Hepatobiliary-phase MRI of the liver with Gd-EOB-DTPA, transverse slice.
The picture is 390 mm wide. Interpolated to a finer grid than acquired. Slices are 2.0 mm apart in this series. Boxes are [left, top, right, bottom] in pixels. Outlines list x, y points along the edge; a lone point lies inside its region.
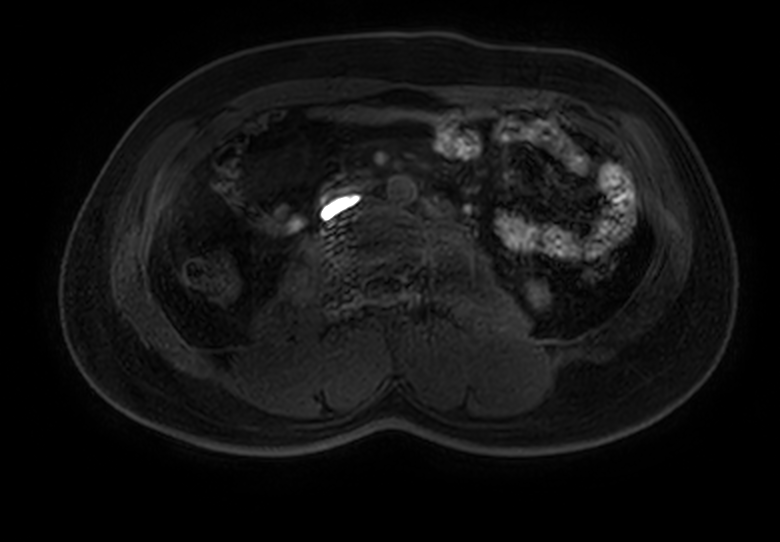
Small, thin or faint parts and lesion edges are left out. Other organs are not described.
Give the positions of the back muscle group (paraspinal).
The right back muscle group (paraspinal) lies at outline 374,318 381,318 389,348 389,367 379,389 355,407 331,413 282,413 258,403 238,385 238,372 244,360 276,340 306,328 326,332 355,328 362,320. Left back muscle group (paraspinal): outline 432,316 441,316 486,338 499,338 545,352 549,356 549,385 543,390 543,397 529,411 505,417 476,417 459,407 438,411 426,405 412,380 406,377 398,359 398,344 422,320.